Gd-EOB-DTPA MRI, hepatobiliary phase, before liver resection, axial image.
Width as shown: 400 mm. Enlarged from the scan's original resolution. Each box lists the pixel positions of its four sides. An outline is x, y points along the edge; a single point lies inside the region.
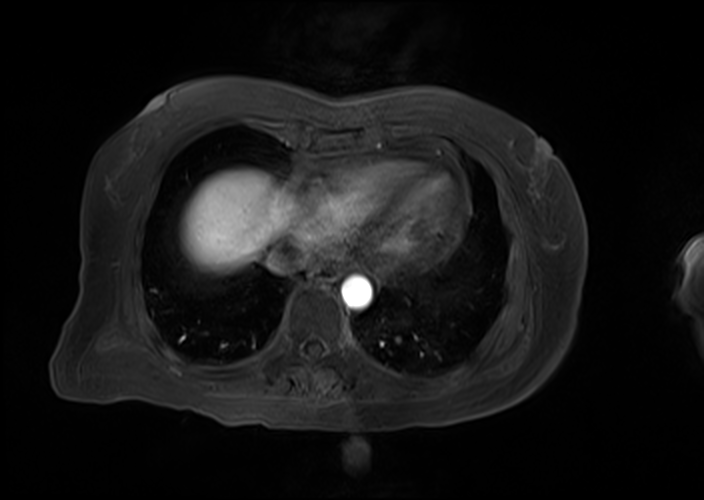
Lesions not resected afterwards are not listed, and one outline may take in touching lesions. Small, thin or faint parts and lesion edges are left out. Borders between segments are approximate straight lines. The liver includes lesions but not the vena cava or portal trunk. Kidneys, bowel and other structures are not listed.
{"liver": "left=180, top=172, right=285, bottom=269"}
No resected lesion lies on this slice.